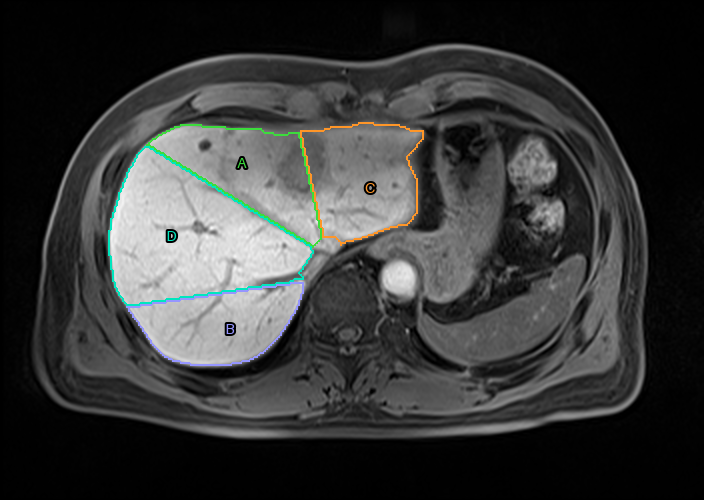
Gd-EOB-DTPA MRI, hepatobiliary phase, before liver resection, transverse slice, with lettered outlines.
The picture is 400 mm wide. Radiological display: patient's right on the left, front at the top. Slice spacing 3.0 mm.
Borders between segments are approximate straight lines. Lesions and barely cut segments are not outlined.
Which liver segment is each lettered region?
A: segment IV
B: segment VII
C: segment II
D: segment VIII